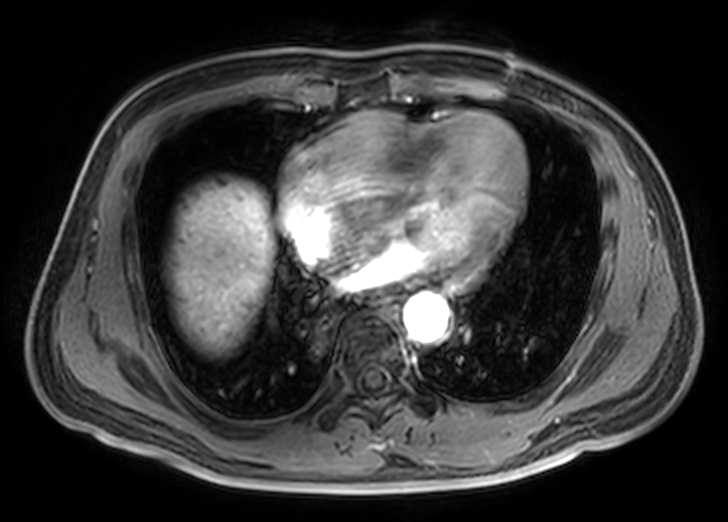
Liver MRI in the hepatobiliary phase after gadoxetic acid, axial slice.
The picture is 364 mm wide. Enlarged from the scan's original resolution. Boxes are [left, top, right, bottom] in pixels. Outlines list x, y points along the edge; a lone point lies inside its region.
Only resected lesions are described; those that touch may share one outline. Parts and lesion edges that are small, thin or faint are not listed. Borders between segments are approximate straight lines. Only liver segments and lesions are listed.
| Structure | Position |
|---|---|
| segment 4 | outline 228,182 243,182 253,186 261,194 265,209 220,187 |
| segment 7 | outline 254,262 269,262 267,281 243,337 227,353 212,355 202,351 190,341 180,323 172,274 |
| segment 8 | outline 206,186 219,186 265,210 273,244 269,261 172,273 170,254 178,212 192,192 |
No lesion that was later resected is cut by this slice.